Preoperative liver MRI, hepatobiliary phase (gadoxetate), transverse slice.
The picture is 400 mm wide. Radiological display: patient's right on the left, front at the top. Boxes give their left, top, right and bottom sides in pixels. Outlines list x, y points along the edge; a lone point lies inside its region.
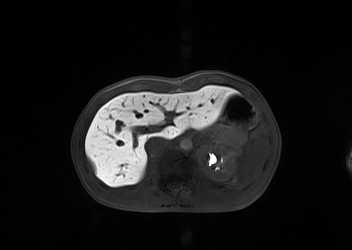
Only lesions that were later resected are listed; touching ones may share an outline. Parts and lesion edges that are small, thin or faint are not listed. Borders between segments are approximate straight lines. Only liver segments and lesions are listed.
On this slice:
- Segment I: outline (172, 125) (175, 125) (183, 131) (179, 135) (171, 139) (166, 139) (163, 137) (156, 136) (156, 134) (161, 129)
- Segment II: outline (207, 85) (228, 87) (234, 89) (236, 93) (227, 100) (218, 117) (208, 126) (198, 130) (191, 127) (184, 130) (181, 129) (174, 122) (174, 118) (179, 114) (177, 111) (179, 94) (199, 90)
- Segment IV: outline (141, 92) (178, 94) (176, 110) (174, 112) (171, 125) (158, 129) (126, 93)
- Segment VII: outline (87, 138) (144, 146) (147, 159) (144, 169) (145, 172) (138, 181) (128, 185) (106, 184) (96, 175) (95, 166) (86, 153) (85, 140)
- Segment VIII: outline (122, 94) (126, 94) (158, 130) (155, 136) (149, 138) (144, 145) (87, 136) (88, 128) (99, 108) (107, 101)
No lesion that was later resected is cut by this slice.